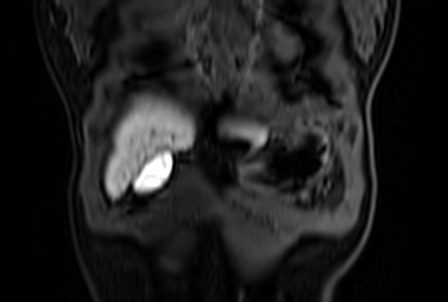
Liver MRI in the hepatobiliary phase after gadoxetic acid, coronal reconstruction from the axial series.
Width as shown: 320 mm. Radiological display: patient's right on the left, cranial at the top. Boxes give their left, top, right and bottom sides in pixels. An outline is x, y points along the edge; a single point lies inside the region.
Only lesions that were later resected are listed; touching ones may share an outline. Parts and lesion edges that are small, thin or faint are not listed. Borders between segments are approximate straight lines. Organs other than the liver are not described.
{"S3": "outline (228, 122) (235, 122) (237, 126) (266, 126) (267, 133) (265, 135) (263, 145) (259, 146) (255, 150) (254, 143) (250, 137) (244, 137) (242, 133) (228, 133) (224, 128)", "S4": "left=140, top=101, right=193, bottom=150", "S5": "left=106, top=117, right=151, bottom=196"}